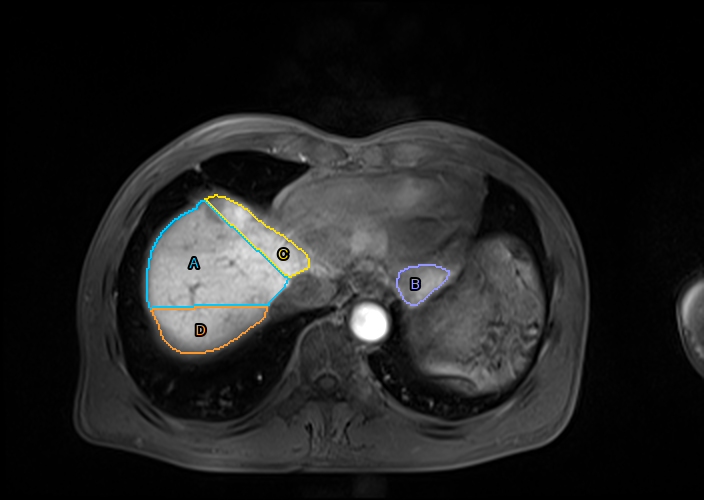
Hepatobiliary-phase MRI of the liver with Gd-EOB-DTPA, transverse slice, with lettered outlines.
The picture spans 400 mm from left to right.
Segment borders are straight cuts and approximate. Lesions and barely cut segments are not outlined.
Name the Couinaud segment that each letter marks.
A: segment VIII
B: segment II
C: segment IV
D: segment VII